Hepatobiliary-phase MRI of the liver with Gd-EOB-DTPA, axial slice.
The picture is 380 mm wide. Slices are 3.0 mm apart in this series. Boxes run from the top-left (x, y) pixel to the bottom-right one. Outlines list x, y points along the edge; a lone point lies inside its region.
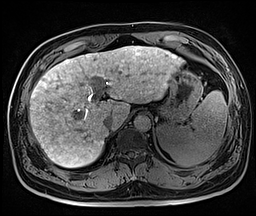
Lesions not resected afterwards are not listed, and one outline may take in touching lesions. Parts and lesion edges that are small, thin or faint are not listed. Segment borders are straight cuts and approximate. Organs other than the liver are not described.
Segment 1: outline 110,99 115,101 123,101 129,105 129,111 126,117 121,124 115,129 112,128 112,117 109,115 105,117 98,109 101,102 107,101. Segment 2: (87, 46) to (182, 102). Segment 4: outline 81,55 87,55 94,76 90,80 89,92 86,95 84,100 39,83 39,81 42,77 54,66 67,59 71,59. Segment 7 is seen at outline 99,124 103,124 107,129 107,134 103,139 101,150 94,160 80,166 68,167 56,163 48,156 47,153 36,137 36,135 38,134 68,129 83,128. Segment 8 lies at outline 38,83 84,101 83,107 74,111 74,116 77,119 82,119 85,116 90,105 95,106 104,117 102,123 35,134 30,117 30,100.